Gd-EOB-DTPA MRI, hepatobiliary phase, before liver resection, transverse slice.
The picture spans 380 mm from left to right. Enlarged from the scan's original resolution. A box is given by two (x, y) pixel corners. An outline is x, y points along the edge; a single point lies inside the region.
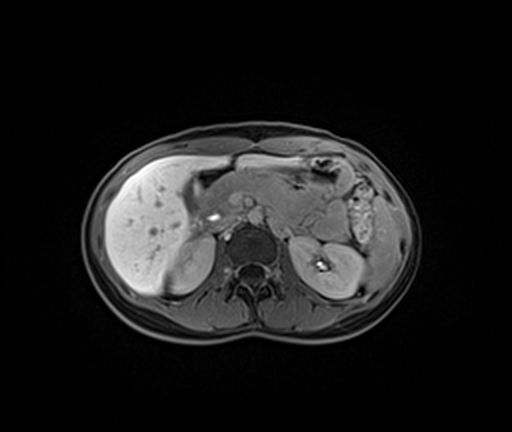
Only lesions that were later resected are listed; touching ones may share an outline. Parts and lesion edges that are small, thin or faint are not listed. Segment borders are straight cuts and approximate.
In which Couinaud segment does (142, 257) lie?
Segment 6.
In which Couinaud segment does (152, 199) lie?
Segment 5.
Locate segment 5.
(106, 156)-(189, 229).
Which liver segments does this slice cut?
Segments 3, 4, 5 and 6.